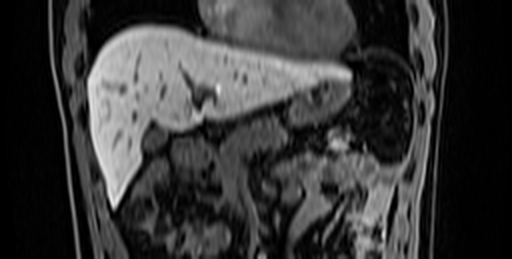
Gd-EOB-DTPA MRI, hepatobiliary phase, before liver resection, coronal reformat.
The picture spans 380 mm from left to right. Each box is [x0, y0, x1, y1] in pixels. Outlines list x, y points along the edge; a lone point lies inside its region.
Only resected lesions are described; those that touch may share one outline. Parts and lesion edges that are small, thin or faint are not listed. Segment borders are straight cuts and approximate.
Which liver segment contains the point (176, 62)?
Segment IV.
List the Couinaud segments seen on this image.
Segments II, III, IV, V and VIII.